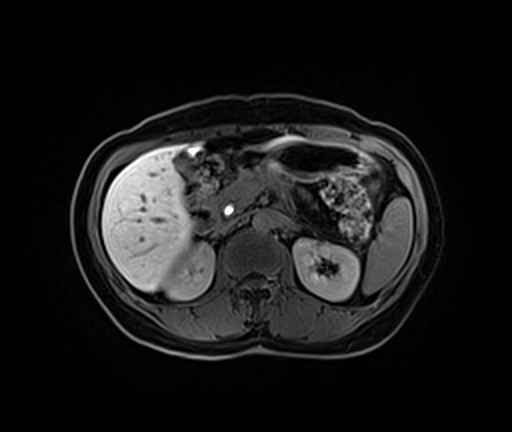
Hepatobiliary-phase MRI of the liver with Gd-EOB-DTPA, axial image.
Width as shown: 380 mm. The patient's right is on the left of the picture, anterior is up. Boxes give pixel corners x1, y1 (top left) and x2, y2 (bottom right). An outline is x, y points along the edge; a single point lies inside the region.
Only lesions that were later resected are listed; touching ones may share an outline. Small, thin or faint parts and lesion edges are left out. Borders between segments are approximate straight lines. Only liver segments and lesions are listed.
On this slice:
- Segment V: (150, 190)
- Segment VI: (143, 251)